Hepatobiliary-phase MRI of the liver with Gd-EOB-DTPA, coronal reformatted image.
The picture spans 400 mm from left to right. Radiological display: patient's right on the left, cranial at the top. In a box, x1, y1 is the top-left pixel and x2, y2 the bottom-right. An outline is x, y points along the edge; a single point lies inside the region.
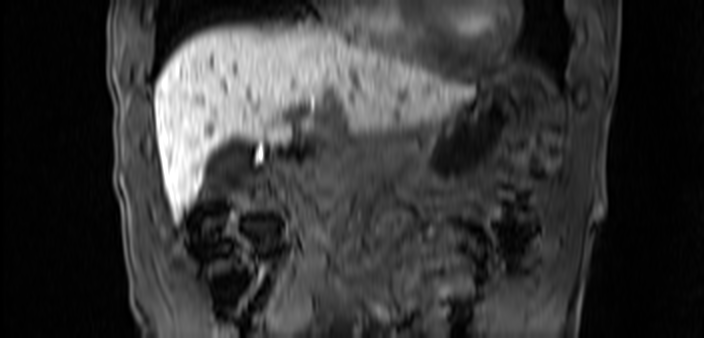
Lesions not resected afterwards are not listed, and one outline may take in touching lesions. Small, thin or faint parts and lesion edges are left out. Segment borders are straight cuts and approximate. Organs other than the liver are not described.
Couinaud segment II lies at (369, 84). Couinaud segment III lies at (328, 128). Couinaud segment IV lies at (287, 68). Couinaud segment V is seen at (182, 155). Couinaud segment VIII lies at (198, 73). The focal liver lesion is seen at x1=312 y1=95 x2=351 y2=142, in Couinaud segment III, extending into Couinaud segment II, 28 mm across on this slice, darker than the surrounding parenchyma.